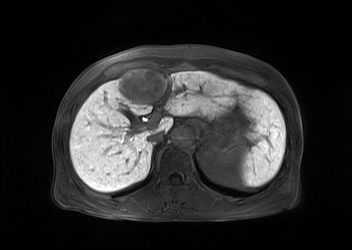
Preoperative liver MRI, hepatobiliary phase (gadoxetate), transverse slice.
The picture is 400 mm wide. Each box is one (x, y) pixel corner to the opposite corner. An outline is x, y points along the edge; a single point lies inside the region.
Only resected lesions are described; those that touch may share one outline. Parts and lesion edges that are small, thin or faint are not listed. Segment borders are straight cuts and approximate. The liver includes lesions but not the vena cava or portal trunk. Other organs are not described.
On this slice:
- Liver: outline 131,69 154,70 166,80 166,87 161,97 152,103 150,111 137,114 130,121 135,128 141,131 149,131 149,134 146,136 146,140 151,144 149,168 143,178 126,186 114,190 99,190 85,182 74,166 70,150 72,128 80,109 90,95 102,85 118,80 and outline 167,116 170,116 173,120 172,125 170,127 170,128 166,131 157,130 157,128 162,118 and outline 183,71 209,72 244,87 260,90 272,99 285,126 285,149 279,168 272,178 257,186 246,185 242,180 239,166 251,142 245,137 249,131 249,119 237,100 233,106 211,118 206,118 203,115 177,115 167,110 164,106 172,92 170,75
- Spleen: outline 236,153 239,153 240,159 238,182 231,183 216,178 205,170 203,159
- Lesion: outline 131,69 150,70 162,76 166,81 166,86 161,97 150,104 142,101 131,101 123,97 117,87 120,80; located in segment 4; measuring 57 mm on this slice; hypointense to the surrounding liver